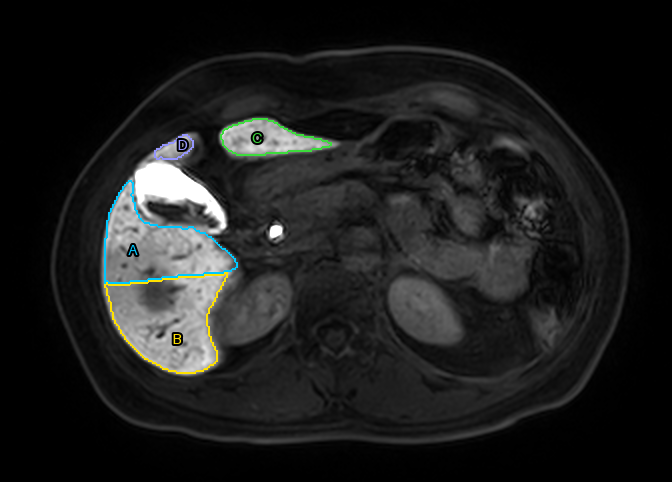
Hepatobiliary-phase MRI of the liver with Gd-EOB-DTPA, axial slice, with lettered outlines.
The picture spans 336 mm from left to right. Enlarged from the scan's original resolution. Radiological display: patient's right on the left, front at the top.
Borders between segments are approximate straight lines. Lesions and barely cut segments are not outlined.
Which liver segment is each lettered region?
A: segment V
B: segment VI
C: segment III
D: segment IV